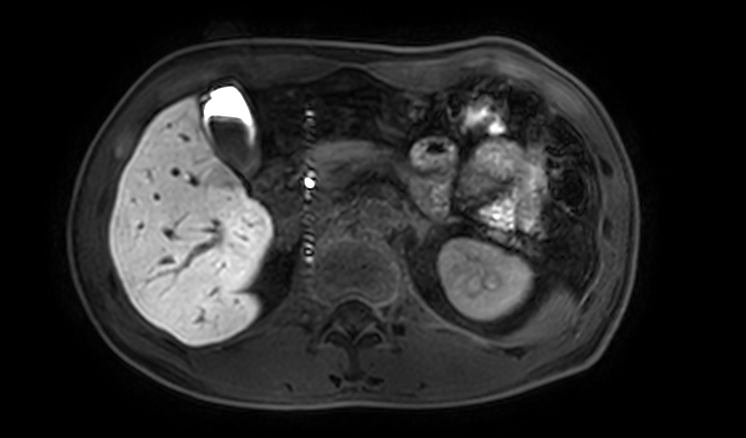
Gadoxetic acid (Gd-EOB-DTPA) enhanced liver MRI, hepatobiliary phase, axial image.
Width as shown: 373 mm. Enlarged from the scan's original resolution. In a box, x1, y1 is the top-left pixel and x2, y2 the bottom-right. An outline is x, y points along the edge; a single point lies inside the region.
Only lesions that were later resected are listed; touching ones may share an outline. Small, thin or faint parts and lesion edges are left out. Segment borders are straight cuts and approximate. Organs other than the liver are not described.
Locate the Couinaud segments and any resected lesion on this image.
S4 lies at outline 186,98 193,98 201,102 199,104 199,127 207,143 158,113 166,104 179,102. S5 is seen at outline 156,114 203,140 209,153 241,182 247,197 269,210 271,233 263,255 114,261 110,226 122,166 142,128. S6 occupies outline 228,256 261,256 257,275 243,288 257,298 259,311 243,331 203,347 184,345 177,335 166,333 136,311 114,269 114,262.